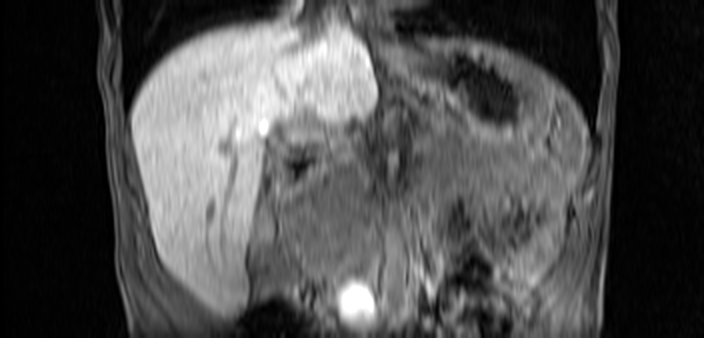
Gd-EOB-DTPA MRI, hepatobiliary phase, before liver resection, coronal reformat.
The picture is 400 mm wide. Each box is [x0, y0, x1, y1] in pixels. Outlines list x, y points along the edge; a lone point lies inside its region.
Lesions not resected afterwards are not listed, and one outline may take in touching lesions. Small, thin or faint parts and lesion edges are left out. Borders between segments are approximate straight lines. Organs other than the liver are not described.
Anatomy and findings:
- Segment I: outline 329,32 354,32 367,48 377,85 377,104 369,120 358,120 353,115 351,120 343,120 340,126 323,126 314,115 312,107 322,83 320,59 328,46
- Segment IV: outline 323,42 327,42 327,46 319,59 321,83 311,107 313,115 307,115 302,126 291,126 288,131 282,131 278,117 290,98 294,80 306,72 308,59 322,51
- Segment V: outline 132,132 283,132 282,136 261,138 265,151 243,260 249,289 245,304 235,307 238,316 215,316 210,305 164,267 154,246 150,202 144,194
- Segment VIII: outline 219,21 288,21 299,27 301,48 321,43 321,51 307,59 305,72 293,80 289,98 277,117 281,131 132,131 132,101 154,64 177,42 204,32 207,26 217,26